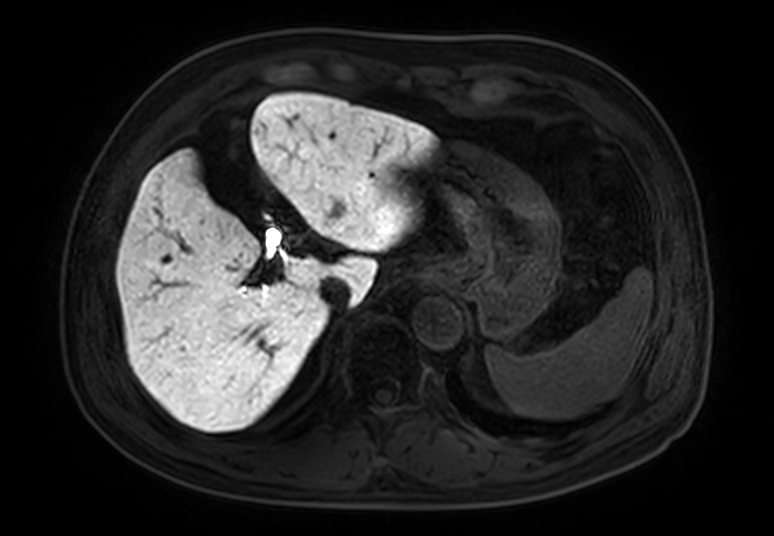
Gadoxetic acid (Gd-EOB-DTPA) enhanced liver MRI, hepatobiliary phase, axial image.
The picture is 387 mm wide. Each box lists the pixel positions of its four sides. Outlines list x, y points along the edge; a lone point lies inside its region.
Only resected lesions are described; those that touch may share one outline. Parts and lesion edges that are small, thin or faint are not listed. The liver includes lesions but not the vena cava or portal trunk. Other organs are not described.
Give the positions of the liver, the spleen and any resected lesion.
The liver lies at outline (184, 152) (195, 152) (203, 187) (259, 242) (248, 286) (267, 290) (288, 277) (292, 262) (310, 258) (341, 262) (365, 256) (379, 268) (359, 301) (350, 301) (341, 279) (319, 282) (327, 302) (319, 333) (271, 401) (237, 427) (208, 429) (180, 419) (144, 389) (128, 361) (118, 293) (128, 222) (148, 176) and box left=252, top=92, right=429, bottom=251. The spleen is seen at outline (638, 270) (645, 270) (651, 280) (651, 311) (629, 369) (605, 401) (584, 407) (575, 417) (530, 417) (502, 401) (484, 363) (490, 346) (505, 348) (518, 358) (557, 352) (602, 315).